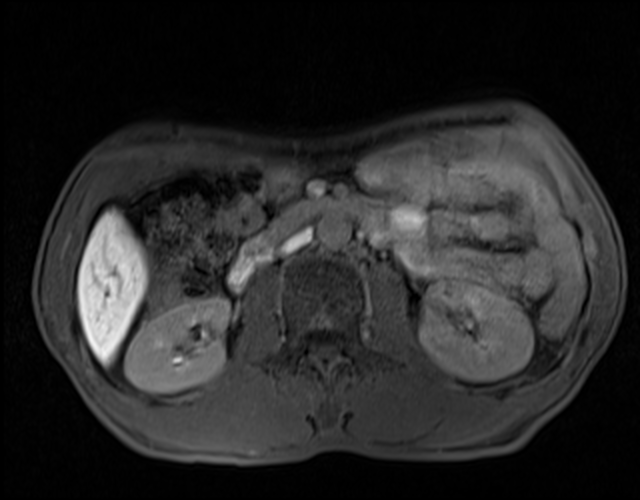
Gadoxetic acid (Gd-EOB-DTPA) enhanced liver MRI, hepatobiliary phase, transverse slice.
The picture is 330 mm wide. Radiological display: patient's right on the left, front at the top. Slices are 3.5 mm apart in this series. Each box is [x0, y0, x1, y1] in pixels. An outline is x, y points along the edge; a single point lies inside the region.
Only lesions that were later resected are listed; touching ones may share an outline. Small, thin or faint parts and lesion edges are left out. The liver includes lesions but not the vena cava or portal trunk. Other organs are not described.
Located structures:
- Liver: outline 108,206 115,206 135,230 147,262 149,289 127,339 104,367 94,355 78,317 78,264 92,224
- Right paraspinal muscle group (erector spinae): outline 250,370 259,370 274,380 301,376 317,386 319,401 315,413 307,416 311,426 307,439 239,447 200,445 152,431 138,417 138,410 144,406 189,408 199,404
- Left paraspinal muscle group (erector spinae): (392, 405)